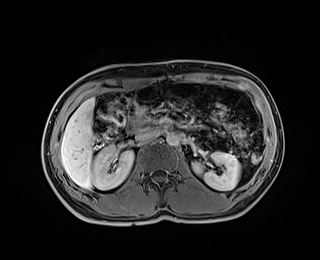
Hepatobiliary-phase MRI of the liver with Gd-EOB-DTPA, axial image.
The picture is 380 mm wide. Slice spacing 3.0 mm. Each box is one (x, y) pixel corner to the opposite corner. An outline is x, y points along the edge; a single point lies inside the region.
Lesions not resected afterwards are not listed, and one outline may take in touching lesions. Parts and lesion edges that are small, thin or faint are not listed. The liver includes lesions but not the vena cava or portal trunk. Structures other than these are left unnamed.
Liver: (61, 97) to (95, 189). The right paraspinal muscle group (erector spinae) is seen at (98, 186) to (157, 214). The left paraspinal muscle group (erector spinae) lies at (165, 185) to (227, 213).